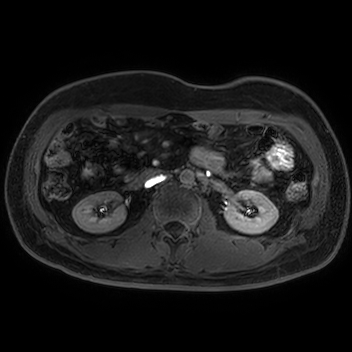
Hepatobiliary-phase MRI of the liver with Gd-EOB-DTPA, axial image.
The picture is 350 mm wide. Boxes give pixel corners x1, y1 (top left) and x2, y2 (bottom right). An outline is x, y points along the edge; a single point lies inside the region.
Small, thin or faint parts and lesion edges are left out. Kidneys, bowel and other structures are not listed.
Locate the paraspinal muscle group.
The right paraspinal muscle group occupies outline 151,231 152,239 164,241 169,245 168,260 160,265 120,267 99,262 84,253 83,246 86,244 113,246 142,238. The left paraspinal muscle group lies at outline 212,234 227,239 254,239 264,249 263,257 254,264 234,269 221,271 209,271 207,269 193,271 187,269 178,258 180,246 193,243 197,239.